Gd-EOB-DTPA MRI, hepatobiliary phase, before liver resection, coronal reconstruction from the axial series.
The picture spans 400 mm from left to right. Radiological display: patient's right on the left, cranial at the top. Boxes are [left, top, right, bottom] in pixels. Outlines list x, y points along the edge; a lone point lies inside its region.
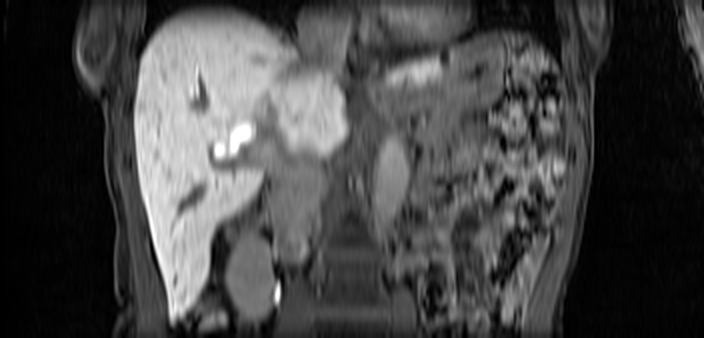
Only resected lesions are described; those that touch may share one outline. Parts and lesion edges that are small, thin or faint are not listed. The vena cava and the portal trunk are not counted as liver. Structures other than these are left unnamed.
The liver lies at outline 180,11 249,11 253,21 273,33 279,48 299,48 299,61 293,64 297,88 302,88 303,74 333,75 345,96 347,141 329,157 293,152 280,136 272,152 241,154 245,164 263,170 255,199 215,223 205,283 191,310 171,321 138,178 134,101 144,48 162,22 and point (431, 68).